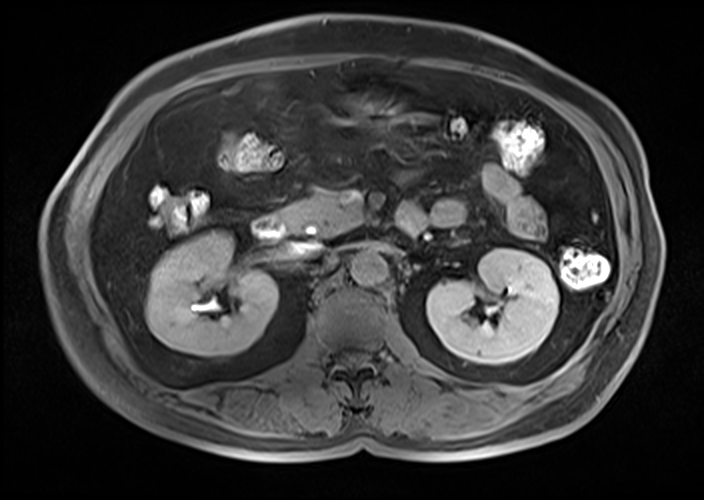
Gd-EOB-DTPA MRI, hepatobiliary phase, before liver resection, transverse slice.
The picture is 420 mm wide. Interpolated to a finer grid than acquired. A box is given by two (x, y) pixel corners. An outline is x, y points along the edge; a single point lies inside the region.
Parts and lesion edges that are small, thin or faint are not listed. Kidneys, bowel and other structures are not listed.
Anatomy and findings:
- Right paraspinal muscle group: (220, 376)-(349, 437)
- Left paraspinal muscle group: (362, 372)-(513, 439)